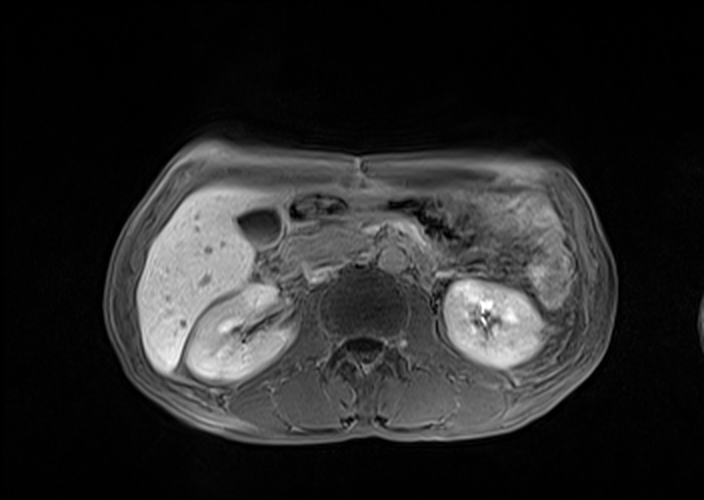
Gadoxetic acid (Gd-EOB-DTPA) enhanced liver MRI, hepatobiliary phase, transverse slice.
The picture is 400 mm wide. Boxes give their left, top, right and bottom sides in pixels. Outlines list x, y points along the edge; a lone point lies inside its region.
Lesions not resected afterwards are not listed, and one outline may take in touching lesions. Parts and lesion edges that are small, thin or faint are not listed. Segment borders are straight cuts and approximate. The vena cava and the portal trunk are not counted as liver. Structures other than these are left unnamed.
Liver: outline (206, 184) (287, 193) (273, 205) (252, 205) (235, 212) (237, 229) (253, 246) (253, 263) (235, 289) (214, 299) (197, 316) (173, 375) (164, 375) (152, 365) (144, 349) (138, 284) (154, 240) (184, 198). Right back muscle group (paraspinal): left=226, top=368, right=357, bottom=427. Left back muscle group (paraspinal): left=378, top=368, right=507, bottom=423.
No lesion that was later resected is cut by this slice.